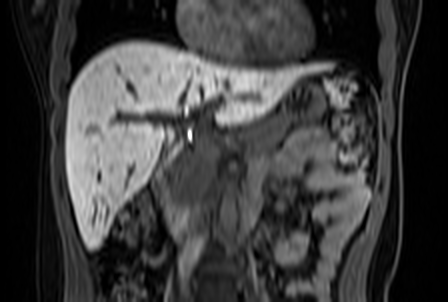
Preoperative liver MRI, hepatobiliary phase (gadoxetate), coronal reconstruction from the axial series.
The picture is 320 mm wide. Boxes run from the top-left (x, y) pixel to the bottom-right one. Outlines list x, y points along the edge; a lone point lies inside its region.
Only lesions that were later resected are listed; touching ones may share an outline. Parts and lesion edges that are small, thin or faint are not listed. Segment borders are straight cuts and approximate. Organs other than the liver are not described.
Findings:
- Couinaud segment II: (216, 63) to (335, 108)
- Couinaud segment III: (216, 109) to (271, 125)
- Couinaud segment IV: (182, 50) to (219, 108)
- Couinaud segment V: (66, 117) to (163, 246)
- Couinaud segment VI: outline 72,197 73,200 76,201 77,204 81,206 83,210 85,210 87,215 87,229 85,231 84,238 82,237 82,231 78,225 78,219 76,216 76,210 74,208 74,202 72,200
- Couinaud segment VIII: (68, 38) to (185, 117)